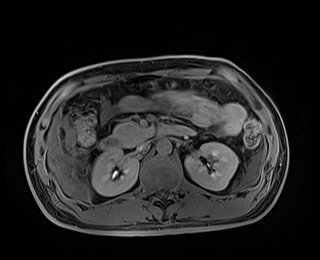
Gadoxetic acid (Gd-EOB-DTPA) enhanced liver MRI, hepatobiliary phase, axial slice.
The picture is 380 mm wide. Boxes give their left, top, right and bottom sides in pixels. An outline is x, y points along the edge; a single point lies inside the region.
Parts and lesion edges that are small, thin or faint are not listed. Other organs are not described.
The right paraspinal muscle group is seen at left=80, top=200, right=160, bottom=224. The left paraspinal muscle group lies at left=168, top=195, right=249, bottom=220.